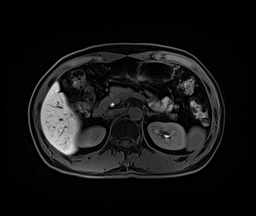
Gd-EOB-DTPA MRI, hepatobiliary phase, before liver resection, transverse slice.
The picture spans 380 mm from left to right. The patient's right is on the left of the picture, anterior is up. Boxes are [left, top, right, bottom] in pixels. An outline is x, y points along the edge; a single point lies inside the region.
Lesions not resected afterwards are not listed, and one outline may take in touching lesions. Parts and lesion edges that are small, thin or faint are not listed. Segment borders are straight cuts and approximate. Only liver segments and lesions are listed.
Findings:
- S5: outline 56,81 58,81 59,89 65,97 67,105 71,108 74,117 42,116 42,106 45,101 45,97 50,90 52,84
- S6: outline 42,117 68,117 75,118 78,121 79,129 74,137 74,143 76,146 76,149 73,153 66,154 60,151 46,138 41,125
This slice passes through no resected lesion.